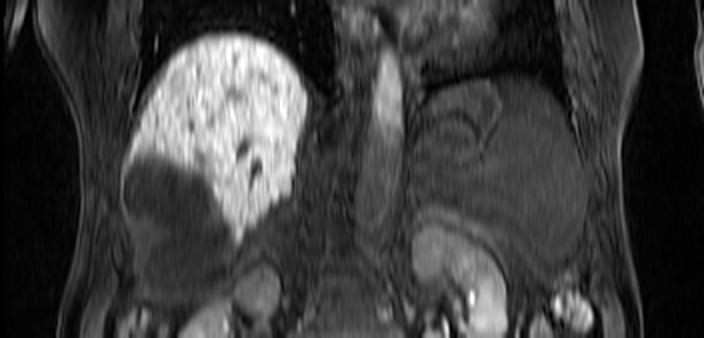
Preoperative liver MRI, hepatobiliary phase (gadoxetate), coronal reformat.
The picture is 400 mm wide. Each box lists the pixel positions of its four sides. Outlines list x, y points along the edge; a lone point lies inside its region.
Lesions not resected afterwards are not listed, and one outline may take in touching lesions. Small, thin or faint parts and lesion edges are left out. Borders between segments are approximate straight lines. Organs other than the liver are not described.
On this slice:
- Segment VI: outline (130, 148) (295, 148) (297, 167) (289, 175) (289, 194) (273, 200) (259, 217) (259, 225) (243, 233) (235, 262) (220, 284) (201, 284) (188, 300) (133, 300) (138, 289) (138, 249) (120, 199)
- Segment VII: outline (217, 37) (256, 37) (279, 48) (295, 64) (305, 96) (295, 147) (130, 147) (140, 127) (154, 127) (160, 120) (146, 112) (154, 96) (164, 93) (168, 80) (190, 79) (204, 72) (180, 58) (188, 56) (193, 42) (214, 42)
- Segment VIII: outline (175, 58) (179, 58) (181, 63) (190, 63) (193, 69) (202, 69) (203, 72) (193, 73) (190, 78) (169, 78) (167, 83) (163, 85) (163, 93) (156, 94) (160, 80) (166, 77) (168, 72) (168, 64) (172, 63)
- Liver lesion: left=120, top=143, right=235, bottom=300; lying in segment VI; longest diameter 92 mm here; darker than the surrounding parenchyma